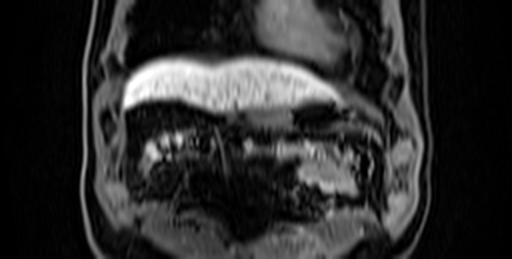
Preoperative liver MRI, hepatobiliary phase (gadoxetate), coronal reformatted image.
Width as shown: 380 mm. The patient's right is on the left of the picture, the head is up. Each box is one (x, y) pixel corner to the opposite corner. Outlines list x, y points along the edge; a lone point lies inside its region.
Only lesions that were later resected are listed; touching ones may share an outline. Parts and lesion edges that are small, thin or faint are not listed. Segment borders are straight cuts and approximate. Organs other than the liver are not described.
{"segment II (left lateral section, superior)": "(192, 57) to (311, 76)", "segment III (left lateral section, inferior)": "(184, 77) to (333, 112)", "segment IV (left medial section)": "(124, 61) to (193, 104)"}
This slice passes through no resected lesion.